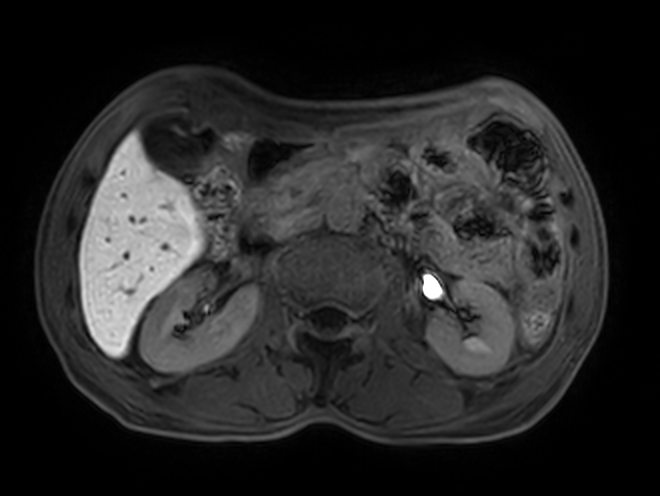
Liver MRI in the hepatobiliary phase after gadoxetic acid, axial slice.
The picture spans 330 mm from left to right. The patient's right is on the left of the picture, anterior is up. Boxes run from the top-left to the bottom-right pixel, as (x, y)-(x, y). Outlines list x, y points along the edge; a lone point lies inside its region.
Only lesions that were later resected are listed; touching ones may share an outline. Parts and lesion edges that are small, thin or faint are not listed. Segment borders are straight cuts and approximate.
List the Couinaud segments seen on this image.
S5 and S6.
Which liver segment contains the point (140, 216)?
S5.
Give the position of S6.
Outline (184, 260) (191, 261) (152, 295) (139, 312) (123, 353) (110, 355) (104, 351) (86, 323) (80, 268).
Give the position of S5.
Outline (128, 136) (139, 140) (147, 161) (156, 170) (183, 186) (195, 212) (199, 232) (197, 253) (193, 259) (183, 261) (80, 267) (80, 248) (92, 202) (114, 154).